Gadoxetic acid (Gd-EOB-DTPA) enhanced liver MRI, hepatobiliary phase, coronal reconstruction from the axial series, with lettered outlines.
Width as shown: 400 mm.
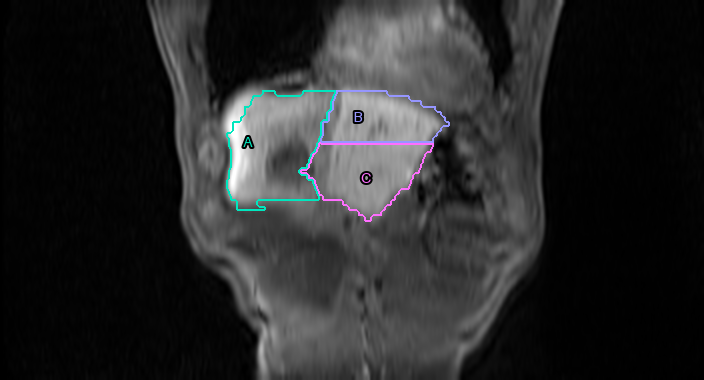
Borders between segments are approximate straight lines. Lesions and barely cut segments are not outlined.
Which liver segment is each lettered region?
A: segment 4
B: segment 2
C: segment 3